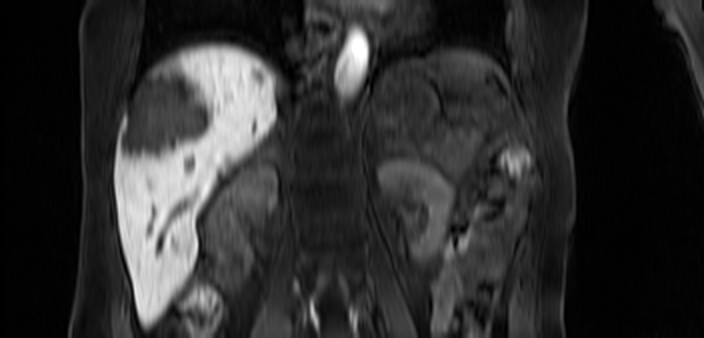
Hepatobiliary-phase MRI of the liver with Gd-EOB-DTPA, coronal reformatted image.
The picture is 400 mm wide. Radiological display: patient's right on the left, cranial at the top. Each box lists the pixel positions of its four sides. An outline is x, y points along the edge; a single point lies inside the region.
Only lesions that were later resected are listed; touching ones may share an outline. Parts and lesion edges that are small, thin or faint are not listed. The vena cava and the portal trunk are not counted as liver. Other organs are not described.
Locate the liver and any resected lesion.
The liver is seen at left=114, top=42, right=275, bottom=326. The lesion lies at left=122, top=58, right=211, bottom=157, 62 mm across on this slice, hypointense to the surrounding liver.